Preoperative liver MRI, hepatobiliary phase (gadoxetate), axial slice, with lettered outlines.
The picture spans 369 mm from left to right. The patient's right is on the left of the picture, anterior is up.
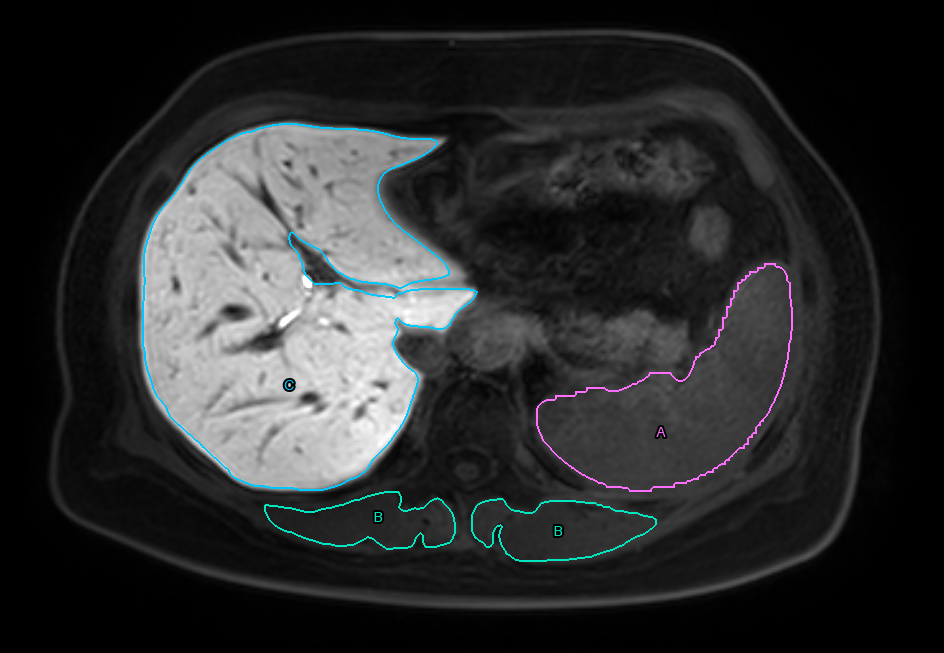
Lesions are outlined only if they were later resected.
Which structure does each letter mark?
A: spleen
B: paraspinal musculature
C: liver